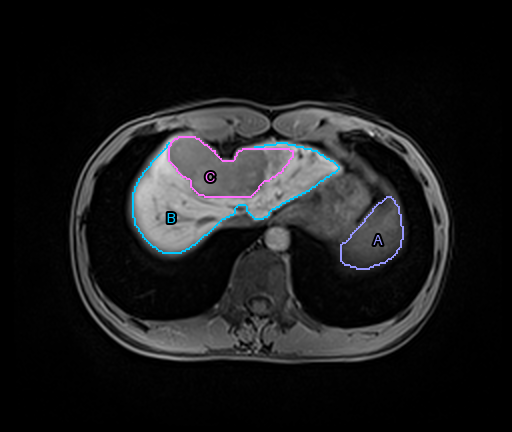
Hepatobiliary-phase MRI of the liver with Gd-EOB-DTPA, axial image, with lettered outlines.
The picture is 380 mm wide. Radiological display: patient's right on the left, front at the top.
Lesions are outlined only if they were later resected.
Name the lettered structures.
A: spleen
B: liver
C: hepatic lesion (later resected)